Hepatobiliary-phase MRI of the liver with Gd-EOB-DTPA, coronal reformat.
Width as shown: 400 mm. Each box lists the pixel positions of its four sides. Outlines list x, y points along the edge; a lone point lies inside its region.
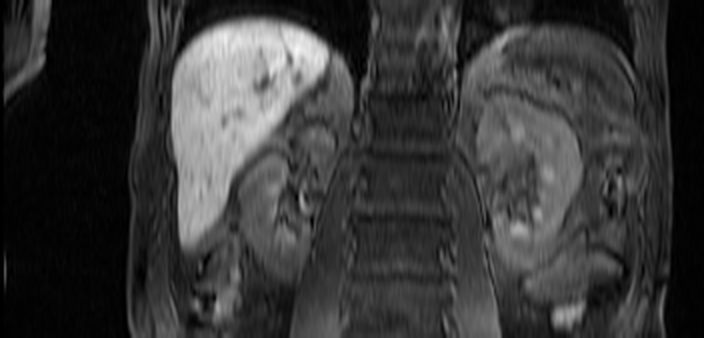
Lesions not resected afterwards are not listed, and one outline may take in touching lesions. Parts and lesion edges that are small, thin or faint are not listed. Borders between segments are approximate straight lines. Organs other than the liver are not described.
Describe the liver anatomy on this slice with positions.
Segment VI lies at outline (170, 127) (269, 127) (267, 135) (233, 170) (227, 180) (225, 204) (192, 247) (178, 241) (176, 202) (180, 191) (176, 188). Segment VII occupies outline (227, 16) (268, 16) (320, 37) (327, 54) (321, 77) (297, 91) (295, 104) (285, 107) (274, 126) (170, 126) (174, 64) (187, 42).
This slice passes through no resected lesion.